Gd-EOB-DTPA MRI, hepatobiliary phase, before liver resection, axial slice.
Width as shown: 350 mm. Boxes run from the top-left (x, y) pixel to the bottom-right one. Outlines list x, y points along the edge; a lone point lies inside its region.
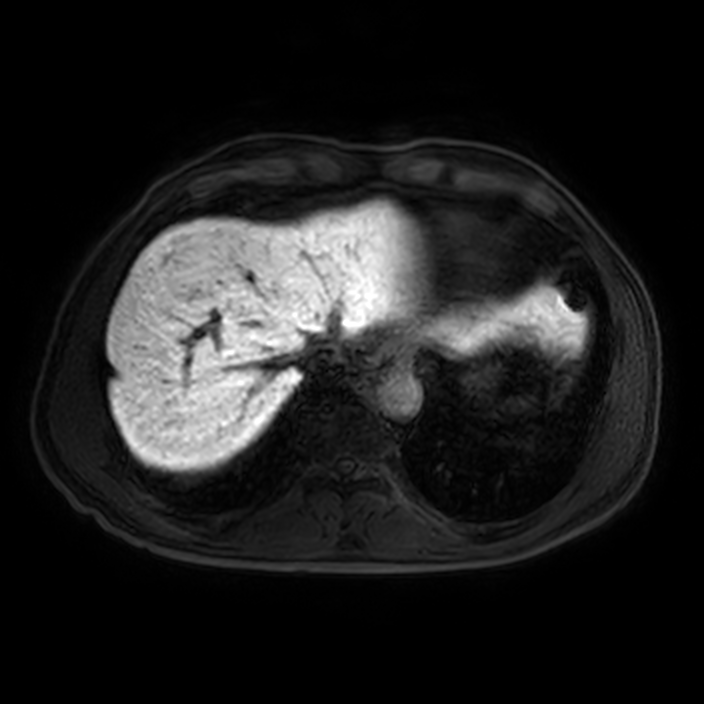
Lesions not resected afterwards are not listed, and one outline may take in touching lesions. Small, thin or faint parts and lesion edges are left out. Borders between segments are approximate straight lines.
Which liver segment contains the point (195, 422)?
Segment VII.
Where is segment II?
Outline 378,200 413,222 403,242 403,285 421,300 422,320 553,290 585,318 579,347 556,351 529,325 517,337 458,351 403,319 355,333 330,323 306,220.
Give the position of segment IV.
Outline 208,218 274,226 305,222 315,291 327,316 327,327 302,337 236,301 158,243 166,234.
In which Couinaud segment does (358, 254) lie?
Segment II.
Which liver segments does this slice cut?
Segments II, IV, VII and VIII.